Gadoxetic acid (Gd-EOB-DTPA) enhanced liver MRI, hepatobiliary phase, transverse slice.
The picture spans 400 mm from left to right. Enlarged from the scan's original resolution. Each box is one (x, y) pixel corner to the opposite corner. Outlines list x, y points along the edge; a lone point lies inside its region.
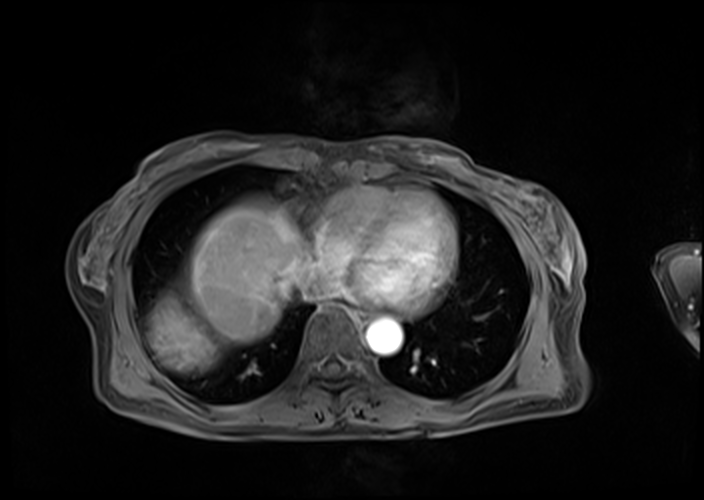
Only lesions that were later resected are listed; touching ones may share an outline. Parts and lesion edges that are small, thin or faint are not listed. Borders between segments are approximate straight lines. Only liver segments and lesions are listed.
{"Couinaud segment VII": "(195, 327)", "Couinaud segment VIII": "(255, 252)", "focal liver lesion": "(146, 210) to (291, 373); located in Couinaud segments VII and VIII; 103 mm across on this slice"}